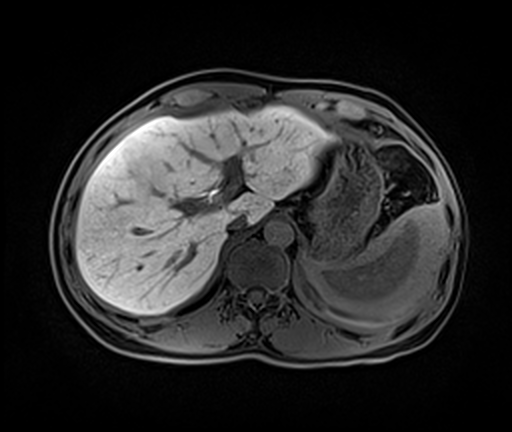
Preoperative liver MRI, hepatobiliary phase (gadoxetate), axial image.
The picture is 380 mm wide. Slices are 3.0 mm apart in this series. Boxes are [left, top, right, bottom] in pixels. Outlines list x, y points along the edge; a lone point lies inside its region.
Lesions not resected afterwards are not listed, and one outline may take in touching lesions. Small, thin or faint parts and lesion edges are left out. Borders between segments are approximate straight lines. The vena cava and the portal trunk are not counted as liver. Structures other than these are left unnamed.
Findings:
- Liver: [76, 104, 341, 313]
- Spleen: outline 410,218 419,228 417,247 411,267 395,291 385,297 364,299 342,295 324,281 328,270 349,272 379,258 390,242 398,239 402,224
No lesion that was later resected is cut by this slice.